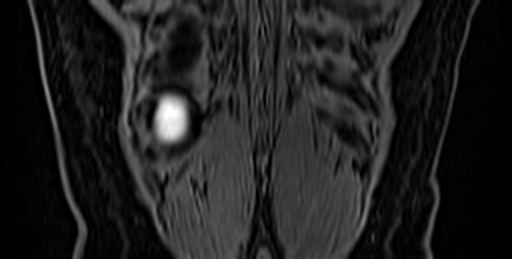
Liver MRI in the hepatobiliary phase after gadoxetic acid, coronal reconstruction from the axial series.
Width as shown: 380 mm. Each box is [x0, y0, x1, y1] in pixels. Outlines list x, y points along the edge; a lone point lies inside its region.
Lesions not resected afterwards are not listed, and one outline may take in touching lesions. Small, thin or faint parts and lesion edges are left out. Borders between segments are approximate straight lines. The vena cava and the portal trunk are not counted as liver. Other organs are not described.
On this slice:
- Liver: outline 165,101 174,101 183,110 185,124 183,132 178,137 163,137 158,128 158,110
No resected lesion lies on this slice.